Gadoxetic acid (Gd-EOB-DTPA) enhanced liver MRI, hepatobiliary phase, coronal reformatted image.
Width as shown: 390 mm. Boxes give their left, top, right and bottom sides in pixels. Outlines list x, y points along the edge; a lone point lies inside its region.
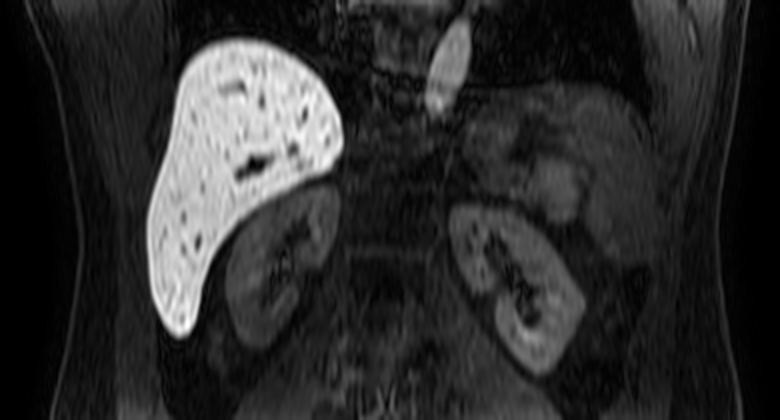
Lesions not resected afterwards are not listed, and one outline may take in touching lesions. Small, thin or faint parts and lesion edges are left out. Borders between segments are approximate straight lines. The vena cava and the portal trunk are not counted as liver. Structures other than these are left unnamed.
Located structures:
- Liver: outline (221, 40) (258, 40) (300, 60) (327, 89) (341, 117) (341, 154) (326, 175) (291, 183) (282, 191) (267, 191) (266, 199) (243, 213) (241, 226) (227, 233) (229, 238) (211, 261) (187, 338) (173, 339) (150, 298) (146, 209) (154, 202) (152, 185) (172, 122) (176, 85) (194, 53)
- Spleen: outline (491, 164) (502, 164) (509, 174) (515, 177) (512, 187) (499, 187) (496, 183) (492, 182) (490, 178) and outline (533, 92) (604, 92) (621, 105) (635, 129) (639, 150) (647, 153) (647, 174) (655, 177) (651, 194) (659, 230) (652, 247) (611, 255) (602, 246) (592, 222) (598, 173) (550, 115) (535, 115) (518, 102)